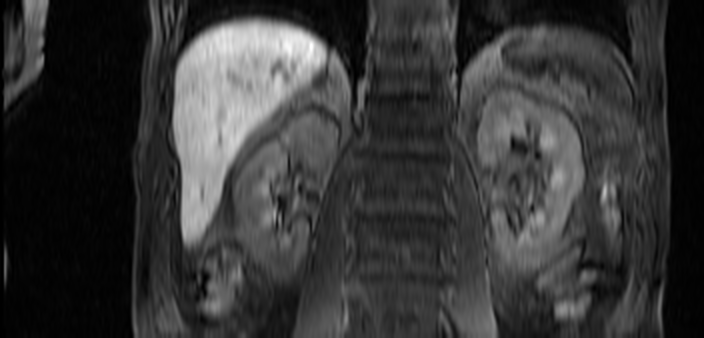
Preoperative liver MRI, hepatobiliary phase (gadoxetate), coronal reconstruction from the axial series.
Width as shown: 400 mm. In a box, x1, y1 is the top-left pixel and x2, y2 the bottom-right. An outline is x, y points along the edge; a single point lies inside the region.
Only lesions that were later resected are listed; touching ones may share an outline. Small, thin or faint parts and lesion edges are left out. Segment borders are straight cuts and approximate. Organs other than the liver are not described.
Segment VI (right posterior section, inferior) occupies x1=172 y1=127 x2=249 y2=242. Segment VII (right posterior section, superior) occupies x1=172 y1=16 x2=325 y2=126.